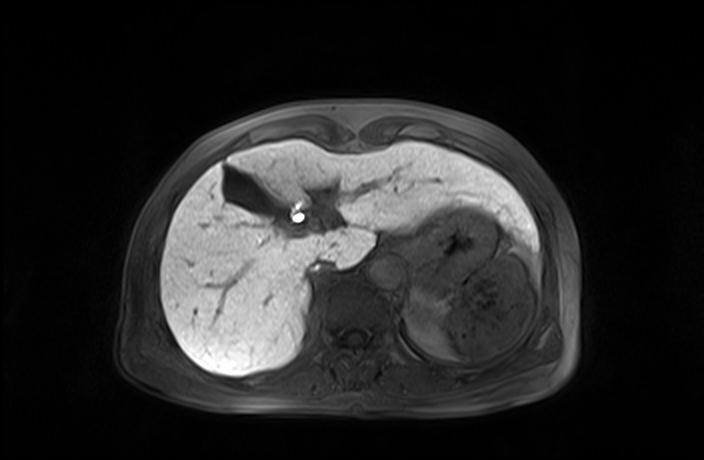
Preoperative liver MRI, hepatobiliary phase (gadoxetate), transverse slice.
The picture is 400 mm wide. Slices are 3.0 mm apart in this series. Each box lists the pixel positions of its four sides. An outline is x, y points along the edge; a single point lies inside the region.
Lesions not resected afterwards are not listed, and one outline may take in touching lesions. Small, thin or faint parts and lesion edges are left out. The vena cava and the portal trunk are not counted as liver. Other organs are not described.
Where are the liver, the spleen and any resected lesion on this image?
The liver occupies outline (218, 162) (225, 201) (257, 214) (274, 232) (307, 236) (361, 228) (375, 234) (375, 245) (349, 267) (338, 267) (325, 257) (314, 257) (307, 264) (303, 281) (309, 288) (309, 301) (297, 353) (281, 367) (247, 375) (212, 373) (188, 357) (172, 333) (162, 301) (162, 264) (174, 214) (186, 192) and outline (294, 138) (340, 156) (379, 152) (400, 142) (427, 142) (467, 156) (497, 172) (519, 194) (537, 226) (537, 251) (479, 205) (448, 203) (409, 223) (372, 229) (344, 219) (338, 208) (348, 192) (337, 179) (308, 189) (305, 205) (292, 205) (278, 203) (255, 175) (230, 165) (230, 158) (246, 148). The spleen occupies outline (506, 258) (517, 258) (521, 262) (525, 283) (529, 284) (529, 305) (525, 306) (521, 329) (505, 347) (500, 347) (489, 357) (460, 353) (444, 333) (442, 324) (450, 314) (456, 313) (464, 294) (478, 278) (490, 266) (497, 266).
This slice passes through no resected lesion.